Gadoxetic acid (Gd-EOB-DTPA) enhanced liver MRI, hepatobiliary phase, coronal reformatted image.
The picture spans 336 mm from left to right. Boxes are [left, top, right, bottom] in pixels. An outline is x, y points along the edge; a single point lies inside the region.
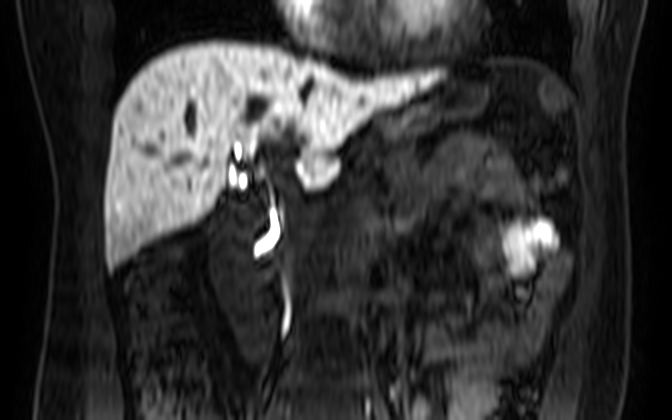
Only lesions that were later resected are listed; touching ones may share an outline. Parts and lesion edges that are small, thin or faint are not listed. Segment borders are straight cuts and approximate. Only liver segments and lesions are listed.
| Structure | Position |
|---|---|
| segment I | outline 299,140 304,140 307,144 324,144 327,148 333,148 337,157 337,170 324,187 304,186 294,166 294,161 300,154 |
| segment II | outline 306,64 326,68 345,80 408,76 411,72 438,72 441,78 404,103 373,107 371,110 379,114 365,115 351,131 297,131 302,100 310,90 |
| segment III | outline 298,132 351,132 351,134 345,135 336,147 327,147 324,143 307,143 304,139 300,139 |
| segment IV | outline 260,48 274,48 305,64 307,83 299,93 301,110 295,127 287,123 267,131 260,126 |
| segment V | outline 112,148 257,150 227,153 229,162 221,163 213,173 211,210 206,215 187,219 126,259 109,263 106,177 |
| segment VIII | outline 195,40 242,40 257,45 261,69 259,103 247,113 247,118 252,120 254,113 259,112 259,126 269,134 255,131 249,137 261,140 255,147 112,147 116,109 134,77 157,56 |
No lesion that was later resected is cut by this slice.